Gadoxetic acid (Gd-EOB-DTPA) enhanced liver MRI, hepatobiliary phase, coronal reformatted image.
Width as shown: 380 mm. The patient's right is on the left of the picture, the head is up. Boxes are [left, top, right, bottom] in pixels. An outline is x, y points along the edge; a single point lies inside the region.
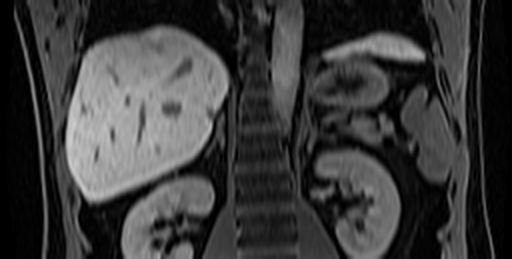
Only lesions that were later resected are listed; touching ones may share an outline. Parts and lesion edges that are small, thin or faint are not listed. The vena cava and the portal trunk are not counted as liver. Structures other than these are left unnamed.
{"liver": "[66, 24, 231, 201] and [324, 32, 425, 64]", "spleen": "[402, 85, 451, 181]"}
This slice passes through no resected lesion.